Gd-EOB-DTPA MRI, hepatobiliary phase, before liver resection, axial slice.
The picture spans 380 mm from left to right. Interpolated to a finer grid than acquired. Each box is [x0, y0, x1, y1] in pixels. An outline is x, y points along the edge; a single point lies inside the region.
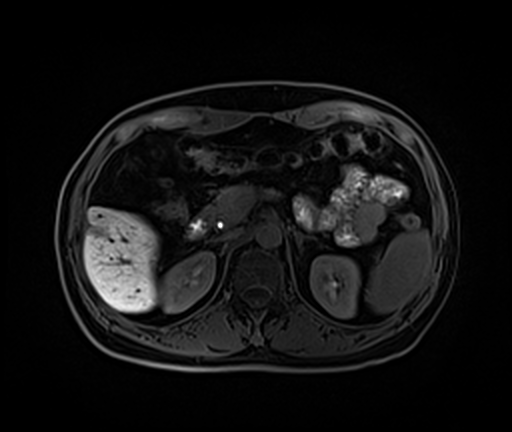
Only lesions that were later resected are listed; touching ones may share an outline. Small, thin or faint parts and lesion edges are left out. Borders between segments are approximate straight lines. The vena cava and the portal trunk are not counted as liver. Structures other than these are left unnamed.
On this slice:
- Liver: outline 90,208 107,208 129,214 147,226 155,236 153,259 149,264 153,284 151,307 143,311 116,309 98,293 90,281 84,261 84,242 86,226 90,223
- Spleen: outline 420,230 429,238 429,269 425,277 393,309 378,311 370,301 370,288 378,268 386,259 392,244 400,236
- Right paraspinal muscle group (erector spinae): outline 216,314 229,314 230,326 241,322 249,332 249,337 241,349 212,347 206,349 205,353 196,353 162,343 166,336 179,334 182,330 209,320
- Left paraspinal muscle group (erector spinae): outline 294,314 311,320 318,328 325,326 328,334 351,336 351,345 332,347 321,353 310,353 301,347 289,351 272,347 272,336 264,335 264,328 276,320 281,320 285,328
- Hepatic lesion: outline 86,226 99,226 100,228 103,228 105,230 105,235 103,237 94,237 93,235 88,235 86,233; lying in segment V; 16 mm across on this slice; hypointense relative to the liver